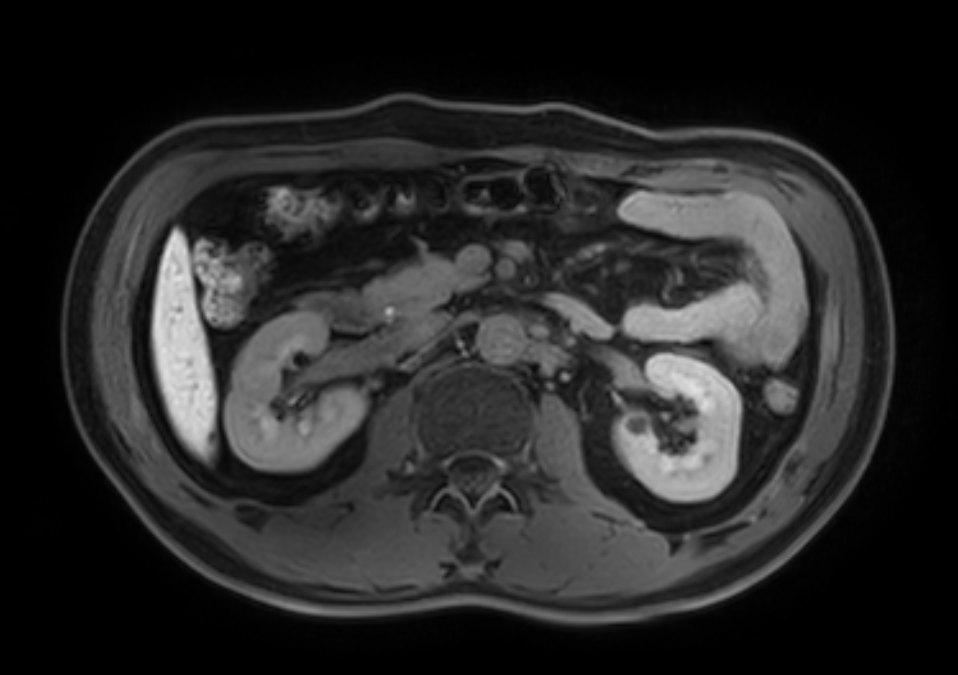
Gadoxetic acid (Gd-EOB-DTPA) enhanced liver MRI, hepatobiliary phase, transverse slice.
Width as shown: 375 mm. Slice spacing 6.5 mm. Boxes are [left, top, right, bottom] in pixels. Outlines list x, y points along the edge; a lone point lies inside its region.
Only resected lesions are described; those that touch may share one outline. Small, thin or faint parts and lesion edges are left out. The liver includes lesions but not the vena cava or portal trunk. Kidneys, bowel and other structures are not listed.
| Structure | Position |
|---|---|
| liver | outline 174,233 182,237 186,248 194,307 213,390 213,419 203,452 194,449 179,432 157,361 157,287 166,246 |
| right back muscle group (paraspinal) | outline 366,493 416,494 409,510 415,521 426,509 454,519 461,544 445,560 444,570 408,581 343,582 288,568 266,550 264,521 353,502 |
| left back muscle group (paraspinal) | outline 529,490 538,490 548,503 562,501 615,523 659,533 670,547 667,564 649,582 597,595 548,595 502,582 495,558 482,549 483,526 496,511 522,515 |